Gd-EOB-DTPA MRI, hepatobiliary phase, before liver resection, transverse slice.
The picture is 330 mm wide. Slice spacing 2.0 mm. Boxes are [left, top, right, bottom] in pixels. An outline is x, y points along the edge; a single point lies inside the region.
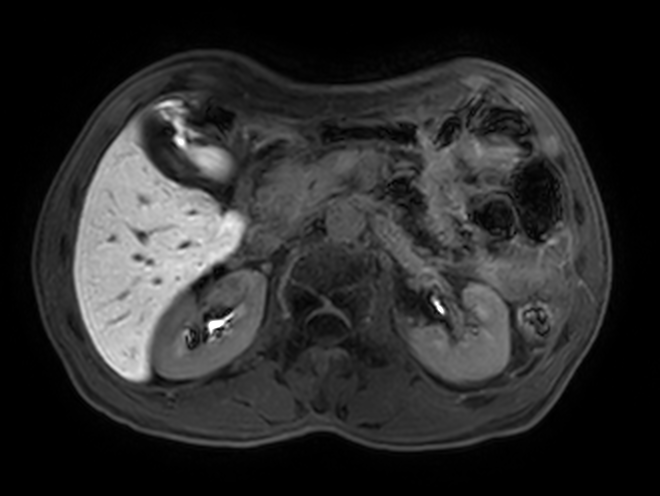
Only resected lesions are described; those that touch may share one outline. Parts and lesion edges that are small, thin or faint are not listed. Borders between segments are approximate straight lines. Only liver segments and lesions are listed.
Segment V: (132, 212). Segment VI lies at (121, 302).
No resected lesion lies on this slice.